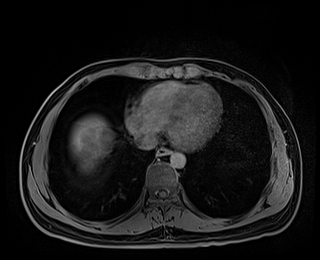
Preoperative liver MRI, hepatobiliary phase (gadoxetate): 9 axial images, cranial to caudal.
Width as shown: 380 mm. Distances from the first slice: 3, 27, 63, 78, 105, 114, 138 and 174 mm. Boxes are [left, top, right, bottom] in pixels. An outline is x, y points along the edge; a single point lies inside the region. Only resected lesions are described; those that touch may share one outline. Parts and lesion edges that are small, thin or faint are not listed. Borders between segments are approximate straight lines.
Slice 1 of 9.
Shows the liver. Hepatic lesion at [79, 128, 115, 172], longest diameter 59 mm here.
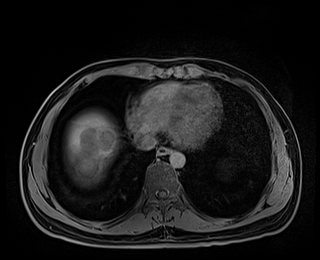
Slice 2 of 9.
Shows segments IV, VII and VIII. Hepatic lesion at [67, 127, 115, 179], in segment VIII, partly also segment VII, longest diameter 67 mm here, hypointense to the surrounding liver.
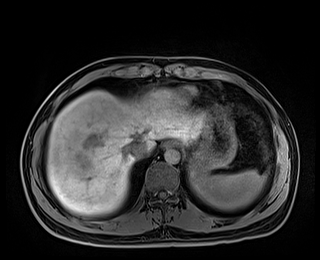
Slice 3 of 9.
Shows segments I, II, IV, VII and VIII. Hepatic lesion at [75, 151, 93, 171] and [82, 129, 109, 150], lying in segment VIII, 36 mm across on this slice (largest piece), hypointense relative to the liver.
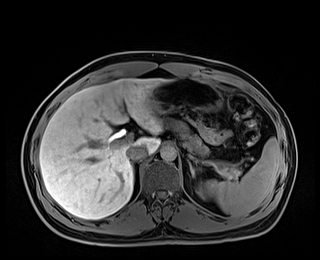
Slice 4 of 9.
Shows segments I, III, IV, VII and VIII.
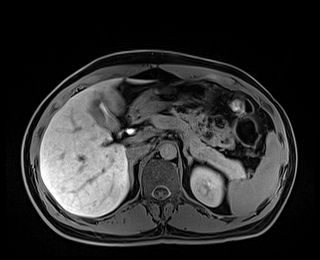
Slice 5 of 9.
Shows segments IV, V and VI.
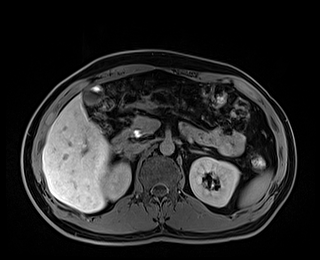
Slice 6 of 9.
Shows segments V and VI.
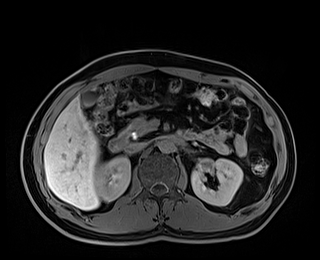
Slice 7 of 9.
Shows segments V and VI.
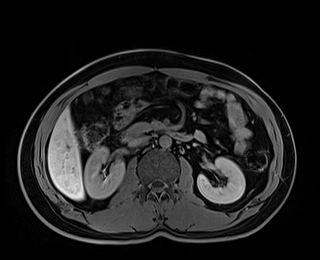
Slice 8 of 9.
Shows segments V and VI.
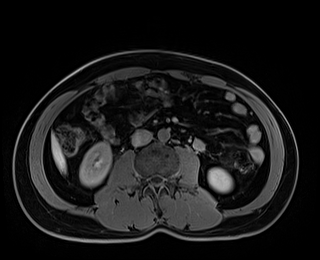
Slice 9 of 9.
Shows the liver.
Overall: hepatic lesion in segment VIII, partly also segment VII, up to 68 mm across; later resected. Pathology result on record: hepatocellular carcinoma. Pathology of the surrounding liver: fibrosis or cirrhosis.